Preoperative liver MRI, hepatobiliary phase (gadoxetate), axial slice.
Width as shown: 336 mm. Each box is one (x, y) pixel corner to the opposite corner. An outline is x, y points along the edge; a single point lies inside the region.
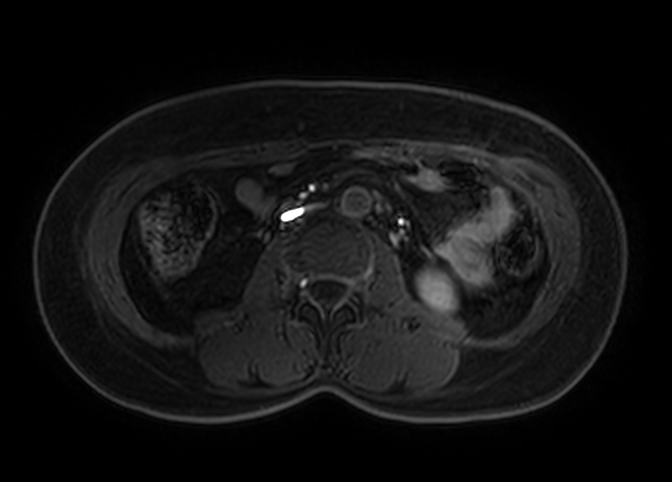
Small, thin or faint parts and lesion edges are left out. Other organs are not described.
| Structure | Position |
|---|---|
| right paraspinal muscle group | (198, 312) to (317, 387) |
| left paraspinal muscle group | (342, 326) to (459, 393) |